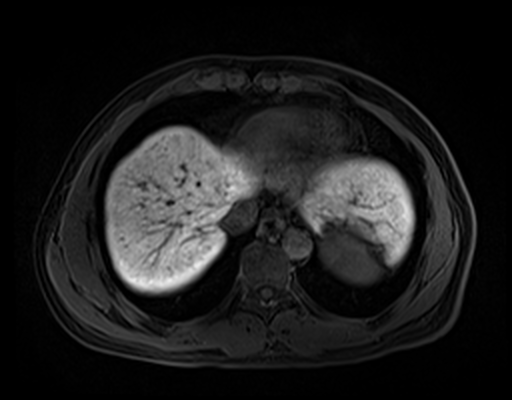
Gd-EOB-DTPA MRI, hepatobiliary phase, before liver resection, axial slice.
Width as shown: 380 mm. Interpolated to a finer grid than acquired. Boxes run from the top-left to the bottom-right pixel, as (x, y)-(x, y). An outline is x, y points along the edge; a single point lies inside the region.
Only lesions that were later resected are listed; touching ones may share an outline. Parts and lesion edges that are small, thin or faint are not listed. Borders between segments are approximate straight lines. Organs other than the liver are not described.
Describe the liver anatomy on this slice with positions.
Segment II (left lateral section, superior) occupies outline (240, 158) (245, 158) (246, 160) (249, 160) (257, 168) (257, 171) (259, 172) (259, 183) (257, 184) (257, 187) (251, 193) (248, 193) (247, 195) (246, 195) (246, 180) (244, 179) (244, 172) (242, 171) (242, 166) (240, 165) and point (286, 180) and outline (346, 160) (385, 164) (403, 184) (411, 212) (411, 231) (403, 253) (395, 261) (388, 259) (384, 244) (372, 235) (376, 227) (373, 219) (336, 217) (326, 219) (316, 229) (304, 217) (302, 198) (312, 176) (328, 164). Segment IV (left medial section) occupies outline (174, 126) (189, 128) (203, 136) (218, 150) (235, 154) (239, 158) (245, 180) (245, 195) (229, 205) (214, 201) (136, 153) (146, 138) (164, 128). Segment VII (right posterior section, superior) occupies outline (206, 224) (217, 224) (223, 232) (223, 245) (193, 277) (175, 287) (159, 291) (138, 289) (122, 277) (114, 263) (114, 248) (155, 240) (184, 228). Segment VIII (right anterior section, superior) lies at outline (132, 152) (143, 156) (198, 194) (229, 206) (227, 211) (215, 223) (192, 225) (155, 239) (110, 249) (106, 233) (106, 192) (114, 170). The liver lesion occupies (266, 162)-(303, 199), located in segment II, longest diameter 29 mm here, darker than the surrounding parenchyma.